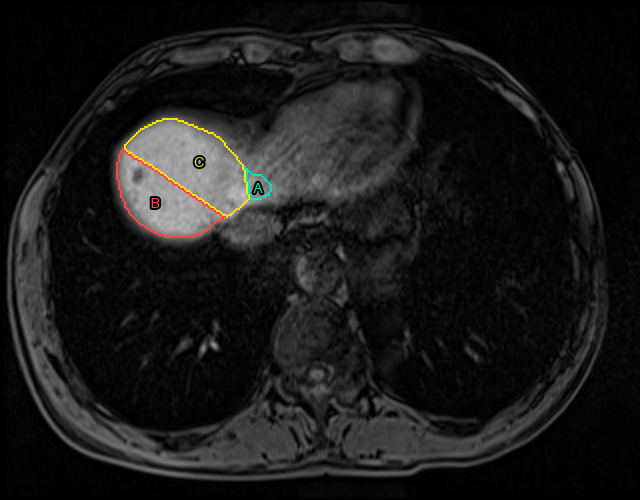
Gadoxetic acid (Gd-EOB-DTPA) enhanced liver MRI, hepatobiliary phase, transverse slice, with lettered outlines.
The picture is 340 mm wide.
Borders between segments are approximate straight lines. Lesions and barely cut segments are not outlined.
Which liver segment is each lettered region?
A: S2
B: S8
C: S4